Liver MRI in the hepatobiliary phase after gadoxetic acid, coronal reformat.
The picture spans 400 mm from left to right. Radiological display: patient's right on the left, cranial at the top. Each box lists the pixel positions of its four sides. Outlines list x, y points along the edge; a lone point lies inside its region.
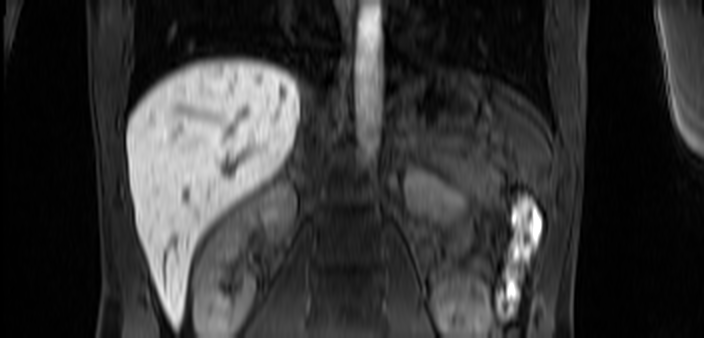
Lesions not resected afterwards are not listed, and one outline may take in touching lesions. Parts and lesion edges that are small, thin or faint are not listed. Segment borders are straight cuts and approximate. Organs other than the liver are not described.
Couinaud segment VI: outline (130, 180) (263, 180) (260, 189) (255, 189) (248, 200) (239, 200) (220, 216) (205, 233) (203, 241) (197, 244) (187, 281) (185, 315) (179, 326) (172, 326) (158, 299) (156, 281) (150, 273) (136, 230). Couinaud segment VII is seen at left=126, top=58, right=299, bottom=179.